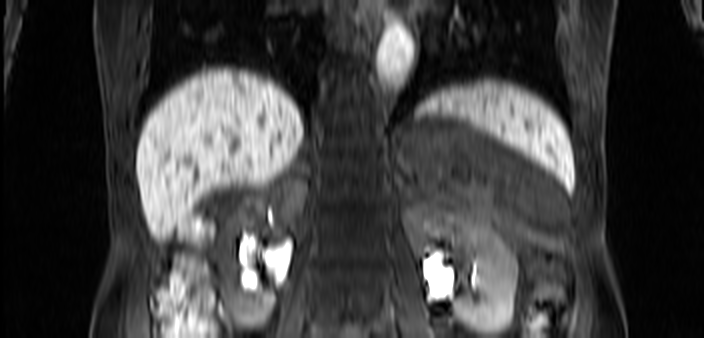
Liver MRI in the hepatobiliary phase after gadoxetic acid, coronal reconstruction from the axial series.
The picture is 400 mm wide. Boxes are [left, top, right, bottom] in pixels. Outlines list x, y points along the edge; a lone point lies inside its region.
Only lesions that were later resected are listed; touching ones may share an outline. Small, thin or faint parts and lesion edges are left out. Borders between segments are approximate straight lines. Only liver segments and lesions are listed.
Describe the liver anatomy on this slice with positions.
S2 lies at outline 475,79 506,79 509,85 521,85 523,90 530,90 544,100 559,120 416,120 414,112 426,104 438,85 472,85. S3 occupies outline 471,121 562,121 567,128 575,165 573,194 568,194 566,186 554,173 546,172 544,163 535,163 524,152 515,152 488,131 477,131 470,125. S6: outline 147,121 299,121 301,141 291,162 272,179 264,184 227,184 224,189 211,189 193,202 191,215 177,223 170,237 153,237 136,172 138,143. S7 lies at outline 205,69 242,69 245,74 270,79 293,101 299,120 148,120 176,85 182,85 193,74 202,74.
This slice passes through no resected lesion.